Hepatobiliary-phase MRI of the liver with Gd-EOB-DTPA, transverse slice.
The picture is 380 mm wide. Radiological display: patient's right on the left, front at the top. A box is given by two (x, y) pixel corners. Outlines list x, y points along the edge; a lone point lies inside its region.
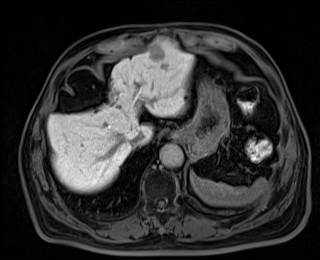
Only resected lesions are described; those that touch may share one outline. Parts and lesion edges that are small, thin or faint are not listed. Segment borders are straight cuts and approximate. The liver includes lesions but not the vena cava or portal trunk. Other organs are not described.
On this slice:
- Liver: outline (158, 37) (172, 39) (195, 58) (186, 112) (180, 117) (156, 116) (143, 102) (138, 124) (152, 127) (151, 142) (139, 146) (144, 138) (140, 131) (129, 141) (130, 150) (107, 187) (92, 192) (67, 187) (53, 167) (53, 149) (47, 132) (49, 116) (75, 115) (108, 103) (112, 67) (132, 55) (142, 54)
- Spleen: outline (192, 171) (199, 179) (228, 184) (235, 189) (240, 187) (249, 189) (257, 180) (263, 178) (267, 183) (267, 187) (261, 195) (247, 205) (224, 206) (212, 204) (202, 199) (193, 189) (190, 182)
- Hepatic lesion: (148, 42)-(165, 62); in Couinaud segment II; measuring 26 mm on this slice; hypointense relative to the liver